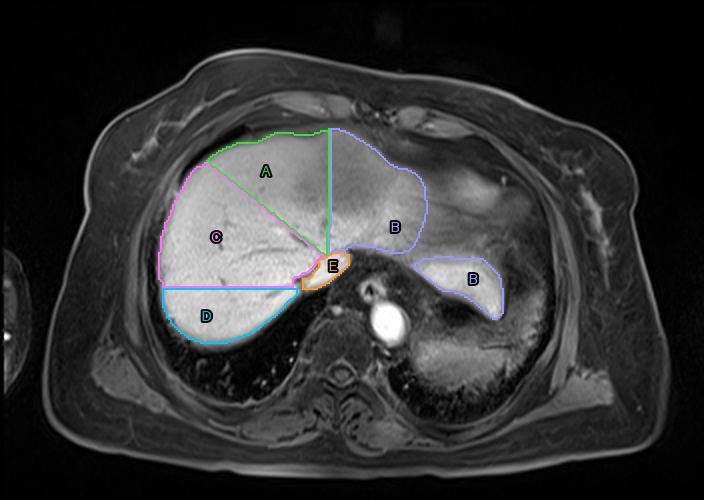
Liver MRI in the hepatobiliary phase after gadoxetic acid, axial image, with regions outlined and lettered.
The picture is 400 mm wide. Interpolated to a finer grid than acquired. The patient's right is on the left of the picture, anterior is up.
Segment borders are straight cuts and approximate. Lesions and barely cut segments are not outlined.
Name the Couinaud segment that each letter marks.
A: Couinaud segment IV
B: Couinaud segment II
C: Couinaud segment VIII
D: Couinaud segment VII
E: Couinaud segment I